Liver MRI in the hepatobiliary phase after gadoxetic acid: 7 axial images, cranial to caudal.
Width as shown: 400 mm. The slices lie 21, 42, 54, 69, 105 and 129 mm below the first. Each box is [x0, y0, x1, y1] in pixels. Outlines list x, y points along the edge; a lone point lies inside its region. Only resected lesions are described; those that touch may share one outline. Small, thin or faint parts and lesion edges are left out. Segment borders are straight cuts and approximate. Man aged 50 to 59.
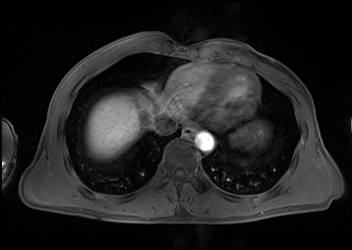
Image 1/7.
Seen here: Couinaud segments IV, VII and VIII.
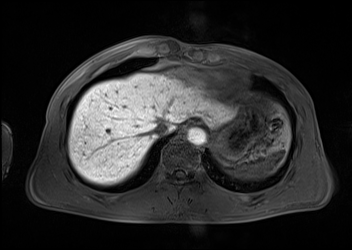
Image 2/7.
Seen here: Couinaud segments I, II, IV, VII and VIII.
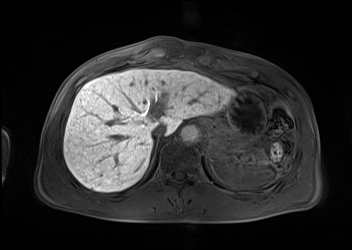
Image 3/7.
Seen here: Couinaud segments I, II, IV, VII and VIII. Focal liver lesion at [159, 93, 167, 110], located in Couinaud segment II, 20 mm across on this slice, darker than the surrounding parenchyma.
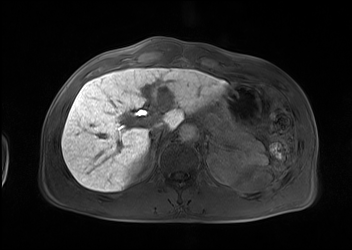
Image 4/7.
Seen here: Couinaud segments I, III, IV, VII and VIII. Focal liver lesion at [156, 85, 175, 111], lying in Couinaud segment III, measuring 32 mm on this slice, hypointense relative to the liver.
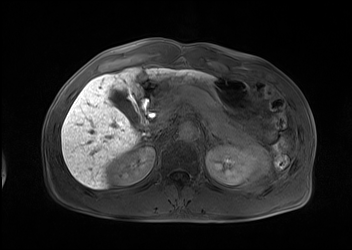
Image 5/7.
Seen here: Couinaud segments III, IV, V and VI.
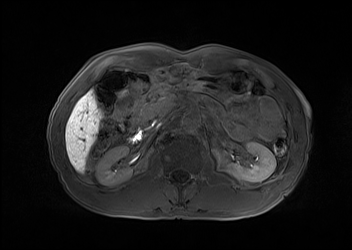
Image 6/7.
Seen here: Couinaud segments V and VI.
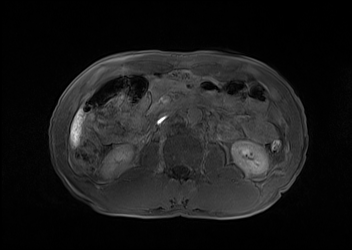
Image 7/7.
Seen here: the liver.
Overall: focal liver lesion in Couinaud segments II and III, up to 32 mm across; later resected. Histology of the resected specimen: hepatocellular carcinoma. Non-tumoral liver on pathology: fibrosis or cirrhosis.